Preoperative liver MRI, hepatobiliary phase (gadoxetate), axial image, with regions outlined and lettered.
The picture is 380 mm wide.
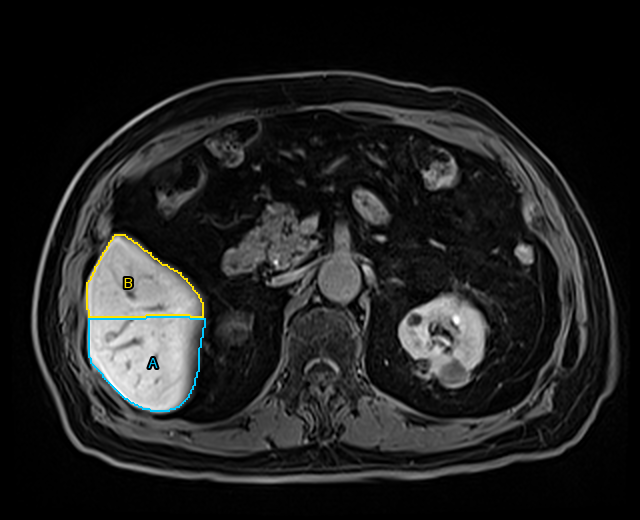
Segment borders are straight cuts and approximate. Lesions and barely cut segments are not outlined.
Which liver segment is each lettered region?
A: segment VI (right posterior section, inferior)
B: segment V (right anterior section, inferior)